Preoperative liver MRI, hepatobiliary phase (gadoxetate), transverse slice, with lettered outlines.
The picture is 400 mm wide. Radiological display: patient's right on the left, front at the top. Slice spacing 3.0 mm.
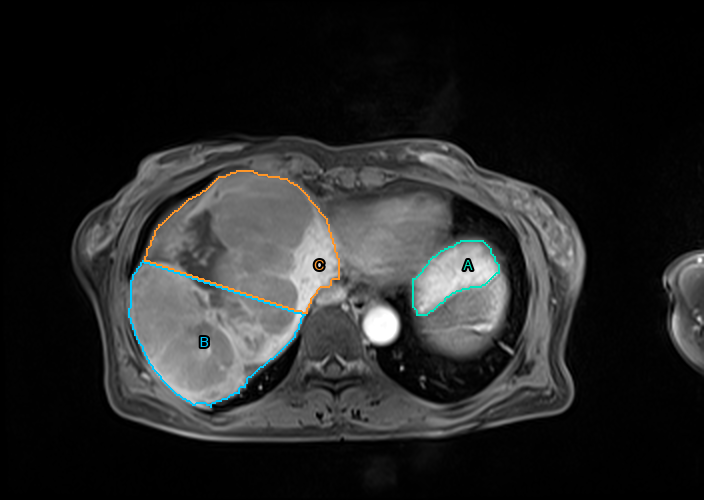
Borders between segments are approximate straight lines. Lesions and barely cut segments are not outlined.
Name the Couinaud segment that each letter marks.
A: segment 2
B: segment 7
C: segment 8